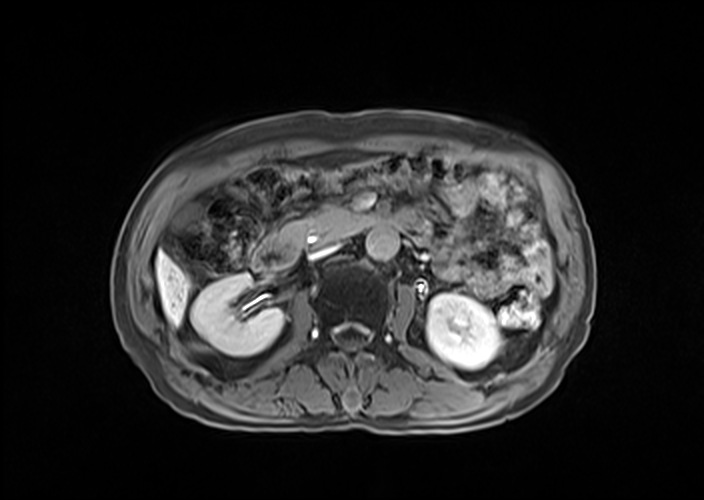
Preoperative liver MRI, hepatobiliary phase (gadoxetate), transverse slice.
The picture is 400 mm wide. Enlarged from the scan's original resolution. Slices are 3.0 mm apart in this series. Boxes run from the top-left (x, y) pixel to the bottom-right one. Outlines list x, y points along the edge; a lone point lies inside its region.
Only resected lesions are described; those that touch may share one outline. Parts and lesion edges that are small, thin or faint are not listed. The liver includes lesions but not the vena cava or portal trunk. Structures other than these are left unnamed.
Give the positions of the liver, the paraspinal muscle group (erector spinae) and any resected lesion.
The liver is seen at outline 158,246 163,248 165,255 187,278 185,307 183,308 179,325 172,325 172,322 164,309 162,290 160,289 160,282 158,281 158,268 156,267 156,262 158,261. Right paraspinal muscle group (erector spinae): outline 294,366 307,366 318,378 322,366 343,370 343,387 331,392 335,415 309,411 299,415 266,415 226,403 226,390 262,380 283,380. The left paraspinal muscle group (erector spinae) lies at outline 368,366 386,372 399,368 422,380 459,384 481,392 483,403 475,409 449,415 414,415 409,409 391,415 370,413 372,394 360,385 360,372.
This slice passes through no resected lesion.